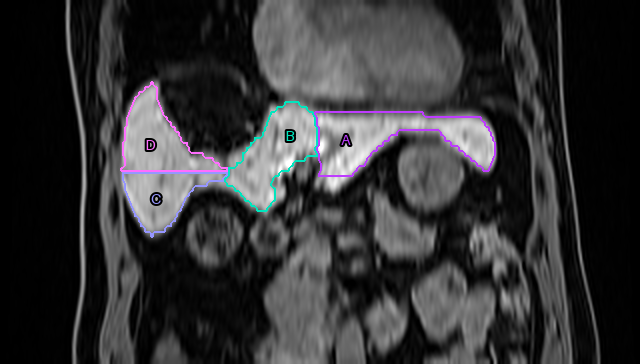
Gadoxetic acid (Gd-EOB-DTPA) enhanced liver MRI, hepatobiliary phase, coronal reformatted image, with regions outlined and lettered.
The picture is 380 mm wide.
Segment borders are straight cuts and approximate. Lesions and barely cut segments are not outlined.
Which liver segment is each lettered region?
A: segment II
B: segment IV
C: segment V
D: segment VIII